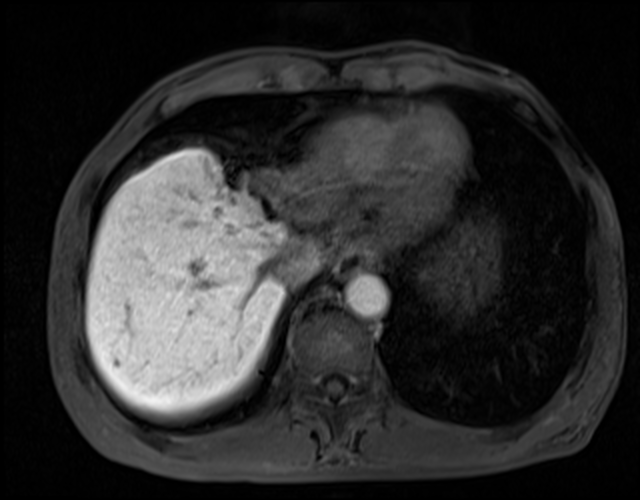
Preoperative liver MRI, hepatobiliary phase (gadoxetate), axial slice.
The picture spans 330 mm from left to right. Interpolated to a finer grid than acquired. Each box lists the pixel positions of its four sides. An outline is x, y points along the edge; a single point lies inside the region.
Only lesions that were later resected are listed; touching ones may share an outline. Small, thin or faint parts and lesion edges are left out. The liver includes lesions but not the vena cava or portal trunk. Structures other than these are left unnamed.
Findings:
- Liver: left=86, top=146, right=287, bottom=419